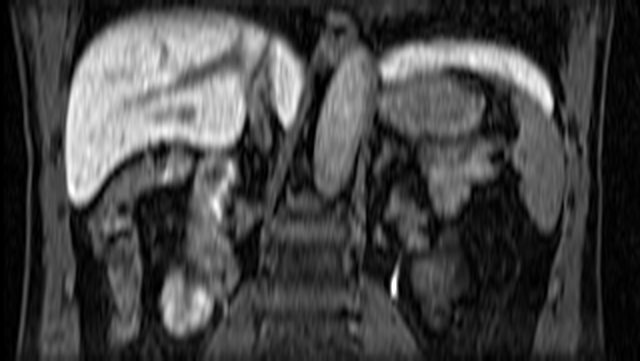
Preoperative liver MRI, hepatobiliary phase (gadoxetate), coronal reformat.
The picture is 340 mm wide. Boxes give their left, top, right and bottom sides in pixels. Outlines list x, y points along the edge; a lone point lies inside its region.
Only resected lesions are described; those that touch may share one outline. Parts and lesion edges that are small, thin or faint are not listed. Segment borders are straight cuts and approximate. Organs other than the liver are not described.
Segment I lies at left=274, top=45, right=301, bottom=123. Segment II: outline (445, 39) (472, 39) (475, 45) (504, 45) (507, 51) (518, 51) (541, 74) (549, 95) (533, 95) (526, 84) (480, 67) (429, 67) (426, 72) (405, 72) (402, 78) (387, 78) (382, 71) (382, 63) (403, 45) (442, 45). Segment V lies at outline (179, 112) (184, 118) (197, 119) (187, 125) (195, 135) (202, 135) (211, 147) (227, 150) (207, 151) (196, 140) (149, 140) (146, 146) (135, 146) (119, 157) (86, 202) (74, 201) (66, 179) (68, 113). Segment VI is seen at outline (184, 113) (243, 113) (243, 122) (230, 146) (211, 146) (202, 134) (188, 128) (198, 119) (184, 117). Segment VII occupies outline (155, 11) (224, 11) (227, 17) (248, 23) (261, 35) (261, 49) (243, 91) (244, 112) (180, 111) (184, 97) (194, 94) (194, 86) (178, 77) (178, 40) (172, 24) (162, 16) (155, 16). Segment VIII: outline (139, 11) (152, 11) (155, 17) (171, 24) (179, 46) (177, 77) (185, 85) (193, 86) (193, 94) (183, 97) (178, 112) (68, 112) (74, 74) (88, 46) (113, 23) (124, 23).